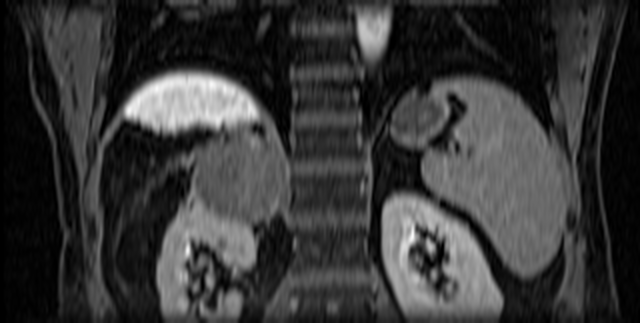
Gadoxetic acid (Gd-EOB-DTPA) enhanced liver MRI, hepatobiliary phase, coronal reformat.
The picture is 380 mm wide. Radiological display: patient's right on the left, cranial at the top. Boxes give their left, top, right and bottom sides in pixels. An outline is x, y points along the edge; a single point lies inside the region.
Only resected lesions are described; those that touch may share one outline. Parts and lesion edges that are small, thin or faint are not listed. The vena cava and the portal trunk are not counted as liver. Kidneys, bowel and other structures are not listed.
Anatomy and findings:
- Liver: outline (172, 71) (203, 71) (238, 86) (257, 112) (251, 129) (261, 141) (277, 142) (281, 195) (254, 226) (221, 221) (212, 211) (201, 211) (196, 200) (198, 157) (188, 152) (211, 136) (222, 136) (222, 130) (206, 120) (193, 120) (190, 130) (149, 130) (126, 114) (137, 91)
- Spleen: outline (467, 86) (504, 86) (522, 101) (541, 127) (557, 167) (563, 220) (549, 261) (532, 277) (508, 266) (484, 223) (466, 206) (433, 191) (424, 175) (424, 162) (433, 151) (455, 156) (460, 150) (458, 132) (472, 107) (458, 92)
- Lesion: outline (225, 121) (256, 121) (251, 129) (259, 139) (277, 142) (281, 195) (254, 226) (221, 221) (212, 211) (201, 211) (196, 200) (198, 157) (188, 152) (211, 136) (222, 136) (214, 127); measuring 65 mm on this slice; darker than the surrounding parenchyma